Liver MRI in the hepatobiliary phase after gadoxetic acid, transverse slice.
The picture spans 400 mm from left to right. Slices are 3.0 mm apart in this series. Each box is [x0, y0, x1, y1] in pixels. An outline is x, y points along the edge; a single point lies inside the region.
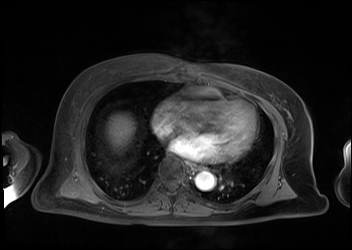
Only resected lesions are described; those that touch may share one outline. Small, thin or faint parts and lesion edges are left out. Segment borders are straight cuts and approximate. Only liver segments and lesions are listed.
Segment VIII is seen at (121, 129).